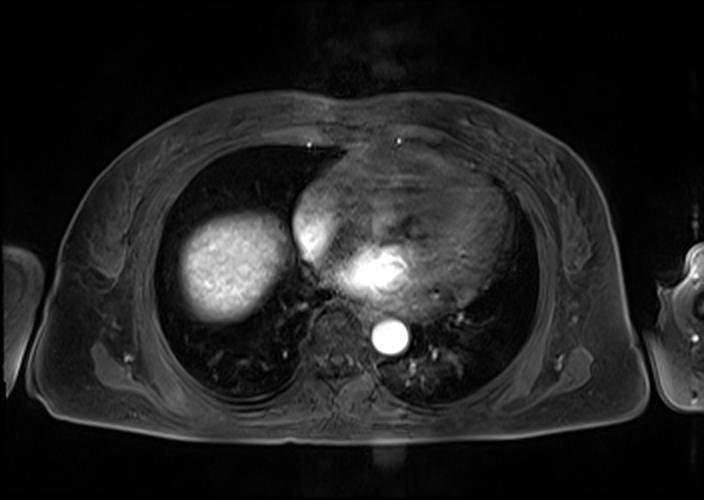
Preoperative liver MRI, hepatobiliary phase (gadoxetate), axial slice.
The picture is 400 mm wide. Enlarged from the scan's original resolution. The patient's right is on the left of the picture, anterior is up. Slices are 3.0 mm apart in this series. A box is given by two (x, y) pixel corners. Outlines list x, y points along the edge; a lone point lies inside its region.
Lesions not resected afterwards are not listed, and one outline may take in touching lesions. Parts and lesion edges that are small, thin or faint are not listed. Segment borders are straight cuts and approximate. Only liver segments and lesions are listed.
{"Couinaud segment IV": "outline (232, 210) (263, 210) (277, 222) (283, 240) (281, 275) (194, 231) (202, 222)", "Couinaud segment VII": "outline (266, 286) (275, 287) (265, 305) (247, 319) (231, 325) (204, 323) (190, 311) (186, 303) (186, 298)", "Couinaud segment VIII": "outline (190, 230) (277, 274) (277, 283) (265, 287) (186, 297) (180, 281) (180, 256) (186, 241) (184, 238)"}
No resected lesion lies on this slice.